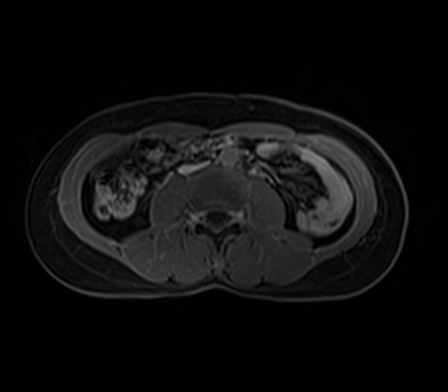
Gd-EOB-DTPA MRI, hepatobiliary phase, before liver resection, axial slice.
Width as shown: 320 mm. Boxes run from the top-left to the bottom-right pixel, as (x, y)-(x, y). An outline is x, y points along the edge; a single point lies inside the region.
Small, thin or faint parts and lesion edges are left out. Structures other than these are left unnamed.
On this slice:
- Right paraspinal muscle group (erector spinae): outline (144, 234) (149, 234) (154, 240) (158, 234) (169, 234) (180, 246) (186, 243) (188, 234) (195, 236) (207, 248) (207, 273) (189, 283) (178, 283) (171, 273) (161, 281) (146, 279) (122, 255) (122, 248) (126, 244)
- Left paraspinal muscle group (erector spinae): outline (246, 234) (251, 236) (254, 248) (260, 236) (277, 238) (278, 248) (286, 242) (295, 244) (313, 258) (313, 265) (305, 275) (291, 283) (276, 283) (271, 279) (262, 279) (257, 283) (240, 283) (230, 275) (228, 248)